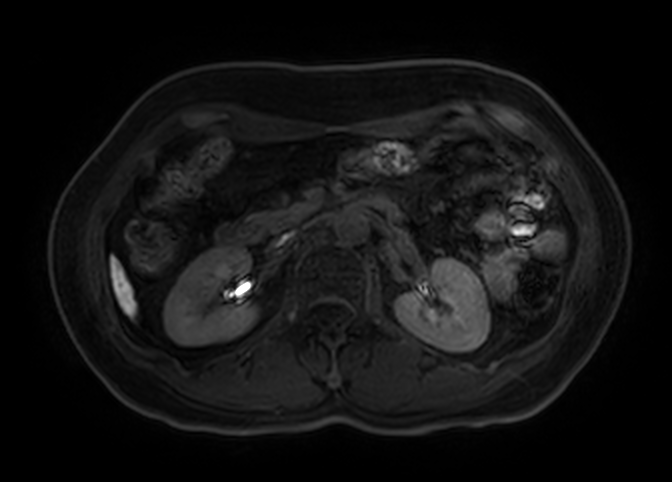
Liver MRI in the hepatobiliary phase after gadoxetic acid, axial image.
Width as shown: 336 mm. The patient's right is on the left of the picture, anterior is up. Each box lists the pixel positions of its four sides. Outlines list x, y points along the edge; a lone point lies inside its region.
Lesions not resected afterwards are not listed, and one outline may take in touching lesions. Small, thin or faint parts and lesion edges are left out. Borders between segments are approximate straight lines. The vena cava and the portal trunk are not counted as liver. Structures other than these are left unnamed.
The liver lies at outline (112, 260) (115, 260) (119, 264) (125, 276) (125, 281) (131, 288) (131, 295) (135, 302) (133, 313) (126, 313) (118, 299) (118, 294) (114, 287) (114, 280) (112, 279).
This slice passes through no resected lesion.